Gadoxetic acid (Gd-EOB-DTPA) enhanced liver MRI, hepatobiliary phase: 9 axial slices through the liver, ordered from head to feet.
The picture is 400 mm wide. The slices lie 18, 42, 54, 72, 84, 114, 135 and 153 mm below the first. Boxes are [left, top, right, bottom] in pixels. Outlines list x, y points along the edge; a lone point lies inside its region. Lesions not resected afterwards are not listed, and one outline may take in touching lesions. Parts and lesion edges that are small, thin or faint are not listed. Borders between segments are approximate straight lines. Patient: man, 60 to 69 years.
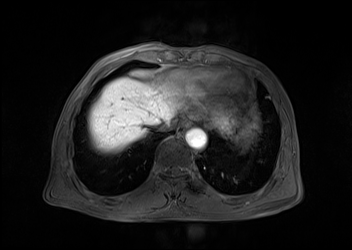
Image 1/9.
Shows segments II, IV, VII and VIII.
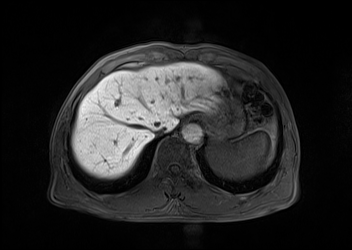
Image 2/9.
Shows segments I, II, IV, VII and VIII.
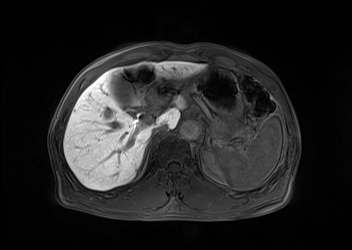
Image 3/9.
Shows segments I, III, IV, VII and VIII. Lesion at [104, 107, 112, 118], in segment VIII, measuring 14 mm on this slice, hypointense relative to the liver.
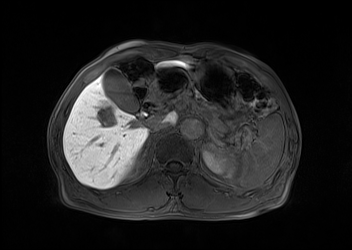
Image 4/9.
Shows segments I, III, V and VI. Lesion at [98, 106, 116, 123], lying in segment V, measuring 25 mm on this slice, hypointense to the surrounding liver.
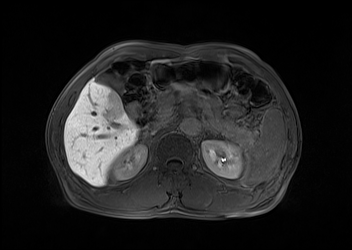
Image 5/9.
Shows segments V and VI.
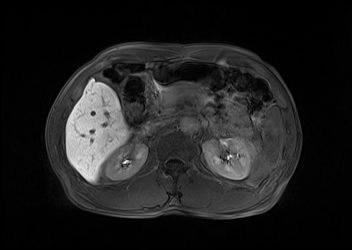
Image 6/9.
Shows segments V and VI.
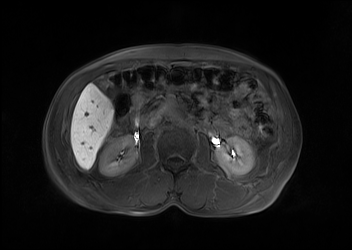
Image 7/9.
Shows segments V and VI.
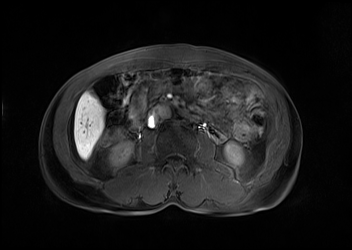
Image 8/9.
Shows the liver.
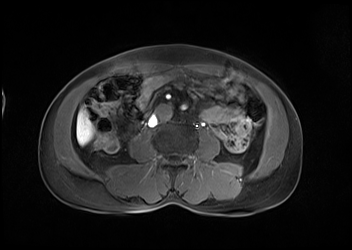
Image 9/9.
Shows the liver.
Summary: lesion in segment V, up to 25 mm across; later resected. Pathology result on record: hepatocellular carcinoma. Non-tumoral liver on pathology: fibrosis or cirrhosis.